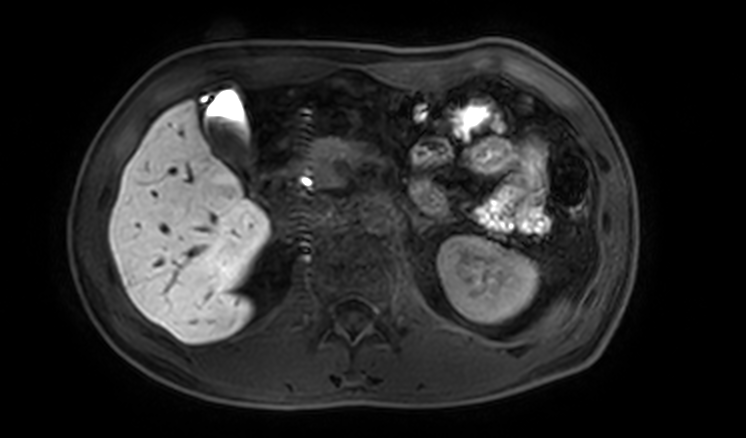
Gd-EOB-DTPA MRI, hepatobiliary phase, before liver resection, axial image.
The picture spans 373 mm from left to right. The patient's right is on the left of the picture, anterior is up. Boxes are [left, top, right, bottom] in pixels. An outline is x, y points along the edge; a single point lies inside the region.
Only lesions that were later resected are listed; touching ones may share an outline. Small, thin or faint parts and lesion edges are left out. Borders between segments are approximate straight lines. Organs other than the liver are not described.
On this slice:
- Segment IV (left medial section): outline 190,100 197,100 195,102 195,123 197,124 201,139 196,137 193,133 186,131 177,123 170,121 167,117 160,115 160,112 164,108 172,104 183,104
- Segment V (right anterior section, inferior): outline 156,116 167,118 199,138 223,169 239,182 239,201 249,200 261,208 271,233 253,257 114,263 110,228 120,176 140,136
- Segment VI (right posterior section, inferior): outline 218,258 253,258 247,275 225,290 230,296 245,296 251,302 253,315 245,327 205,345 186,345 157,323 148,321 128,299 114,265
This slice passes through no resected lesion.